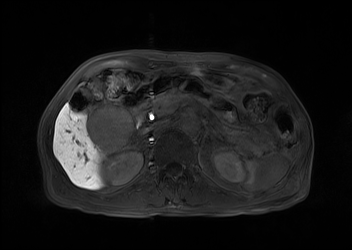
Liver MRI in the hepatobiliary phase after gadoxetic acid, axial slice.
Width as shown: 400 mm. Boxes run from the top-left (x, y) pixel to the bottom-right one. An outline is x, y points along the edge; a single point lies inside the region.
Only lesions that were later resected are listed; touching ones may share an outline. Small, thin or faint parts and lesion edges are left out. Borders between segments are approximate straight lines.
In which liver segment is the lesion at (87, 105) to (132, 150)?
Segment V, partly also segment VI.
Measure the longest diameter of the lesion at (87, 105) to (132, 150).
About 57 mm.
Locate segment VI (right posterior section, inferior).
Outline 54,141 128,142 120,149 102,154 97,164 97,172 102,185 97,189 90,189 78,186 72,182 65,169 55,156 53,150.
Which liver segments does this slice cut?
Segments V and VI.
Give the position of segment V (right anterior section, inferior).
(54, 103) to (132, 141).
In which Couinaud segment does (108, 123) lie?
Segment V (right anterior section, inferior).
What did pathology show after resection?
Hepatocellular carcinoma.